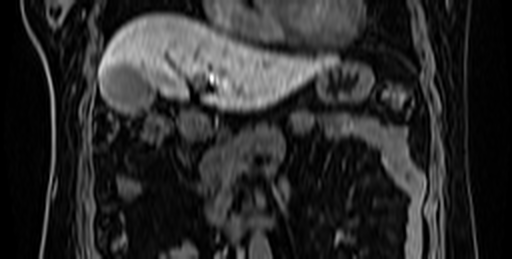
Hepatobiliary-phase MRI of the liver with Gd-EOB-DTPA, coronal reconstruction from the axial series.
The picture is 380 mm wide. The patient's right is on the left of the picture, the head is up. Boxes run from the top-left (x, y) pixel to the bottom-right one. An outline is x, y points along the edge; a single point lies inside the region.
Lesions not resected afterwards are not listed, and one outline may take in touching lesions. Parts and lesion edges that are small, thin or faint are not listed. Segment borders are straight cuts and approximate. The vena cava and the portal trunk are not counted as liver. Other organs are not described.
The liver is seen at outline 157,12 186,16 226,40 263,53 279,53 281,57 333,53 337,63 315,72 265,108 208,104 206,98 218,91 208,76 187,80 186,96 167,96 136,72 117,72 104,83 100,65 110,41 131,20.